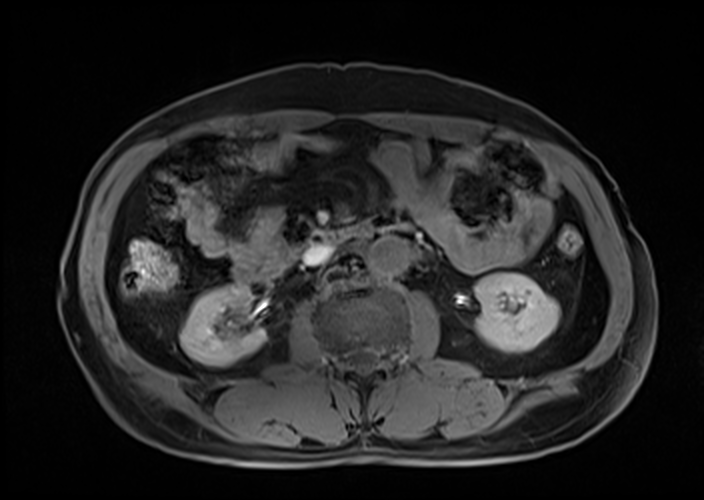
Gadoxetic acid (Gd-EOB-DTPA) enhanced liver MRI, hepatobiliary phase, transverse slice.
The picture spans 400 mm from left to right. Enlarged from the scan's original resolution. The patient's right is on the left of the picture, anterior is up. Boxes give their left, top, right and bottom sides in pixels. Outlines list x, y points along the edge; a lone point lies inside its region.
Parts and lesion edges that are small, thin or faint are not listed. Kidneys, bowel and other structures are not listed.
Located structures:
- Right paraspinal muscle group: outline (310, 378) (328, 386) (343, 386) (361, 402) (359, 423) (345, 428) (347, 437) (341, 443) (322, 443) (307, 435) (302, 435) (293, 447) (248, 443) (236, 437) (216, 417) (218, 402) (230, 388) (277, 388)
- Left paraspinal muscle group: outline (410, 378) (434, 388) (493, 386) (505, 400) (505, 411) (489, 425) (449, 439) (442, 433) (443, 425) (438, 425) (421, 439) (388, 439) (382, 435) (381, 427) (370, 423) (370, 402) (382, 388)